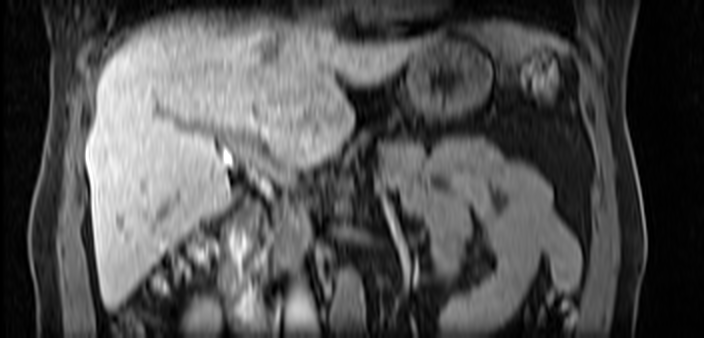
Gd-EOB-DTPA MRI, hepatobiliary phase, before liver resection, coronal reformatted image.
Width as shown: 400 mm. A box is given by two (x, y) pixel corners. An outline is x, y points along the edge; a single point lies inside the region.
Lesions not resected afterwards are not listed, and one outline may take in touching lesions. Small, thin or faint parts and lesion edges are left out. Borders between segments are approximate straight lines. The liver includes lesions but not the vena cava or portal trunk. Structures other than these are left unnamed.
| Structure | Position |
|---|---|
| liver | outline (193, 5) (336, 16) (305, 30) (328, 32) (355, 48) (401, 37) (437, 40) (409, 52) (373, 83) (335, 75) (355, 120) (339, 146) (318, 163) (285, 163) (260, 126) (215, 136) (229, 180) (229, 204) (165, 247) (117, 310) (107, 311) (86, 162) (98, 85) (124, 46) (127, 26) (141, 26) (160, 11) (190, 11) |